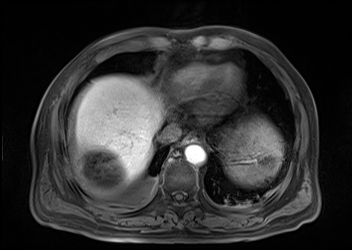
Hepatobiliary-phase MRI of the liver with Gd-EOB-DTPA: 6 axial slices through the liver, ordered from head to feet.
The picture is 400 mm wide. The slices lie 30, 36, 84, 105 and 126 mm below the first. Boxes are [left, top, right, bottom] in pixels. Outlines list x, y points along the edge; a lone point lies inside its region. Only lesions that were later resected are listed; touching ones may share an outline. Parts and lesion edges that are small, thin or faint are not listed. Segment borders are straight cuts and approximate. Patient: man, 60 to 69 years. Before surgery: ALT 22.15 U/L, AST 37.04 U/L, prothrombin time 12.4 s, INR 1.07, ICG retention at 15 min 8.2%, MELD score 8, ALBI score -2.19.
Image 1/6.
Seen here: segments IV, VII and VIII. Hepatic lesion at [78, 144, 127, 189], lying in segment VII, measuring 61 mm on this slice, hypointense to the surrounding liver.
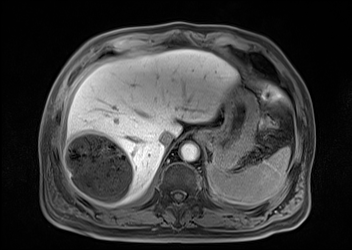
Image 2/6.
Seen here: segments I, II, IV, VII and VIII. Hepatic lesion at [64, 130, 134, 204], in segment VII, longest diameter 93 mm here, darker than the surrounding parenchyma.
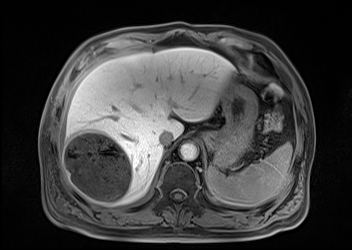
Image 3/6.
Seen here: segments I, II, IV, VII and VIII. Hepatic lesion at [63, 132, 132, 202], located in segment VII, 90 mm across on this slice, darker than the surrounding parenchyma.
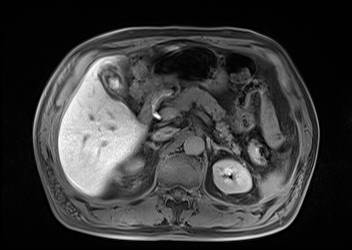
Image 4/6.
Seen here: segments V and VI.
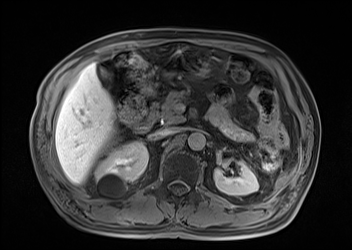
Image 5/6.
Seen here: segments V and VI.
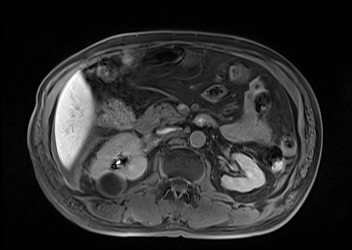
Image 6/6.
Seen here: segments V and VI.
Impression: hepatic lesion in segment VII with extension into segment VI, up to 93 mm across; later resected. Pathology result on record: solitary necrotic nodules of the liver. Pathology of the surrounding liver: hepatitis.
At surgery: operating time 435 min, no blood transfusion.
Outcome: no grade B/C post-hepatectomy liver failure.